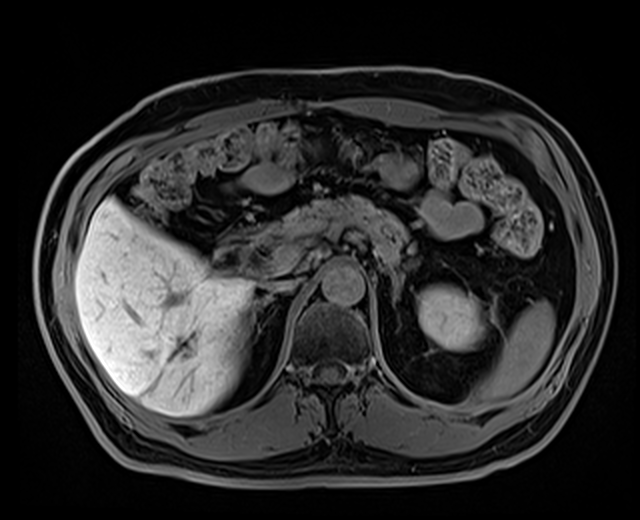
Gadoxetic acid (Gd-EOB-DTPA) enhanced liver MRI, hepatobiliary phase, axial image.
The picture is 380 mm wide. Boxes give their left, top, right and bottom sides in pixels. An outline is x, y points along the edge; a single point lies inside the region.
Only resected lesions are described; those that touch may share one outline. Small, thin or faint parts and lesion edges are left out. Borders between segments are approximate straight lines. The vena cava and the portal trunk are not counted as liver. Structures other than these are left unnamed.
Located structures:
- Liver: outline (106, 200) (113, 200) (132, 220) (150, 232) (189, 250) (212, 278) (235, 278) (249, 284) (249, 297) (237, 316) (233, 338) (237, 377) (233, 385) (205, 411) (193, 415) (168, 415) (144, 405) (139, 397) (118, 387) (86, 337) (76, 303) (76, 270) (92, 216)
- Spleen: outline (540, 302) (549, 306) (555, 320) (555, 329) (543, 361) (513, 393) (491, 401) (480, 399) (478, 392) (492, 379) (496, 366) (500, 365) (504, 346) (510, 341) (514, 326) (534, 304)
- Right paraspinal muscle group (erector spinae): outline (280, 390) (293, 394) (296, 412) (310, 396) (315, 396) (323, 408) (319, 431) (310, 431) (303, 443) (281, 451) (266, 445) (261, 453) (212, 453) (188, 441) (190, 436) (249, 418) (265, 408)
- Left paraspinal muscle group (erector spinae): outline (372, 394) (424, 420) (437, 420) (442, 426) (473, 424) (481, 435) (467, 447) (443, 453) (394, 451) (370, 445) (340, 421) (340, 404) (346, 396) (353, 396) (357, 411) (365, 418)
This slice passes through no resected lesion.